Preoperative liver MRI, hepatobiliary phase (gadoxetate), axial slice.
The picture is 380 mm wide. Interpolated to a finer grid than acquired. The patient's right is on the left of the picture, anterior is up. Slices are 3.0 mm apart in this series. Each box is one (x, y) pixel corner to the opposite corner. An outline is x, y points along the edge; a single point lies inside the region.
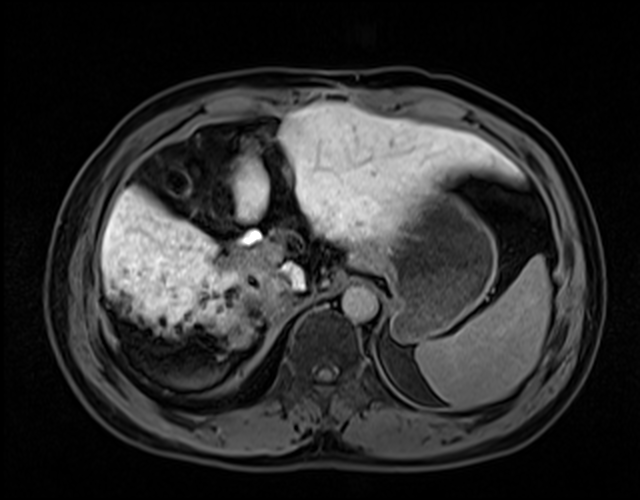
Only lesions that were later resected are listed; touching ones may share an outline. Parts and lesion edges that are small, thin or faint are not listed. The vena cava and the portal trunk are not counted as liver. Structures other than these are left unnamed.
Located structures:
- Liver: (104, 190) to (305, 349) and (234, 156) to (269, 219) and (280, 104) to (517, 241)
- Spleen: outline 534,260 541,262 547,276 547,309 533,361 511,389 495,399 467,405 450,403 418,363 418,348 424,342 445,342 465,332 508,293
- Lesion: (188, 262) to (295, 349); 64 mm across on this slice